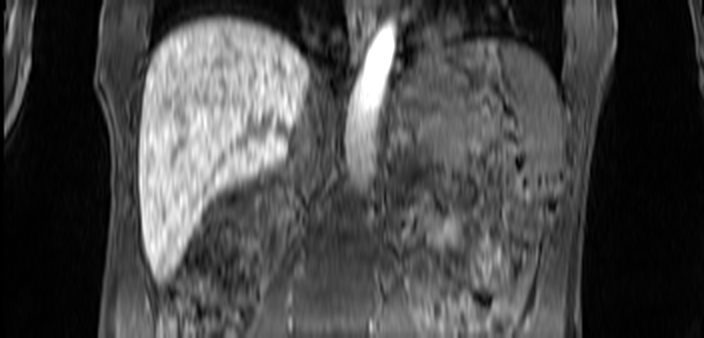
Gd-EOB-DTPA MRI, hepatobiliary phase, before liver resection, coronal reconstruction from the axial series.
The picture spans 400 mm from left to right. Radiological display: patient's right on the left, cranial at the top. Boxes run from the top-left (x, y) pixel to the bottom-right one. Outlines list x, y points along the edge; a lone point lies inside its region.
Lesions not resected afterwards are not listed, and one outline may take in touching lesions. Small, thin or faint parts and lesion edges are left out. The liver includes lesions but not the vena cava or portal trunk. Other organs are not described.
{"liver": "outline 205,16 256,21 276,32 303,59 307,83 293,130 283,138 283,157 247,173 244,179 223,184 191,228 175,273 170,279 153,279 144,252 140,215 140,128 146,75 160,43 187,21 202,21", "spleen": "outline 504,48 521,48 523,53 536,58 551,80 561,117 559,151 562,168 539,173 536,159 524,146 516,101 510,93 512,85 508,83 504,59 500,56"}
No resected lesion lies on this slice.